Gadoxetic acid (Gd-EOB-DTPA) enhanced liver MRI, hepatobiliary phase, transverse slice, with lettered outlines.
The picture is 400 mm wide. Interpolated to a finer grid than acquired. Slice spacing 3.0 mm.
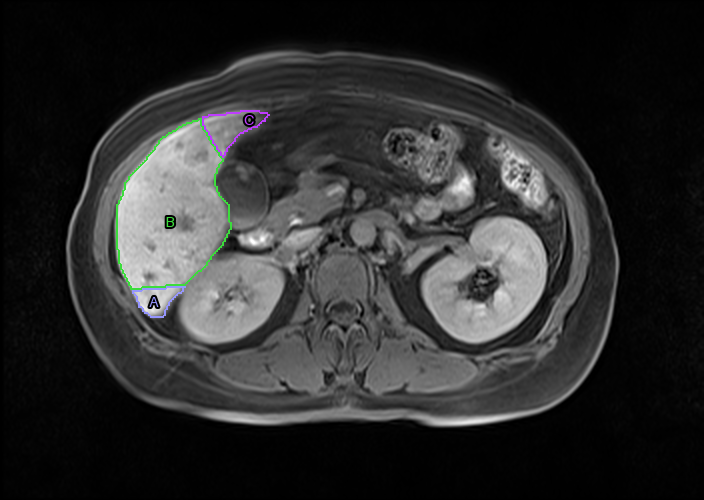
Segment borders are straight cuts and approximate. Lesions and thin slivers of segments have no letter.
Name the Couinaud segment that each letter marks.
A: Couinaud segment VI
B: Couinaud segment V
C: Couinaud segment IV